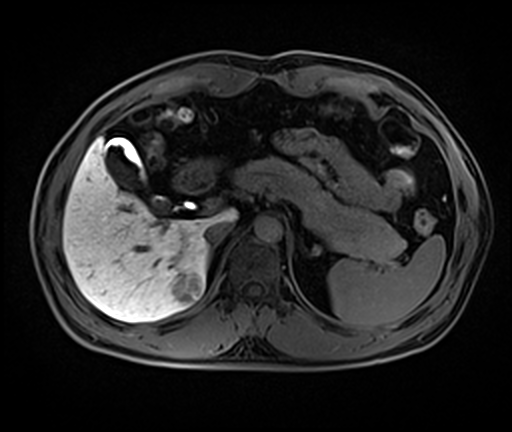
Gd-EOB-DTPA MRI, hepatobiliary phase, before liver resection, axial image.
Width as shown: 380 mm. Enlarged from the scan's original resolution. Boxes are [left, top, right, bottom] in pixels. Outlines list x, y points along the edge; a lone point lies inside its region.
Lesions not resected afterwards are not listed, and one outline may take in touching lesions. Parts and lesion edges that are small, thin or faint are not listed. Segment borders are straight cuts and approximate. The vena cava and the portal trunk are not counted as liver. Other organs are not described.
{"liver": "outline 96,140 101,140 103,163 117,189 137,198 158,224 169,224 174,220 209,220 230,208 237,212 237,217 233,221 210,223 203,232 207,246 205,287 191,305 153,321 124,321 96,307 80,291 64,251 64,212 76,172 86,152", "spleen": "[328, 238, 443, 323]", "focal liver lesion": "[170, 272, 201, 305]; located in segment VI; longest diameter 27 mm here; darker than the surrounding parenchyma"}